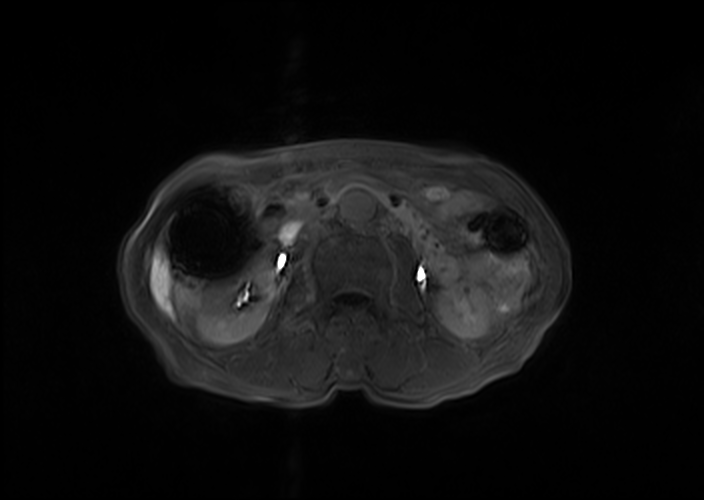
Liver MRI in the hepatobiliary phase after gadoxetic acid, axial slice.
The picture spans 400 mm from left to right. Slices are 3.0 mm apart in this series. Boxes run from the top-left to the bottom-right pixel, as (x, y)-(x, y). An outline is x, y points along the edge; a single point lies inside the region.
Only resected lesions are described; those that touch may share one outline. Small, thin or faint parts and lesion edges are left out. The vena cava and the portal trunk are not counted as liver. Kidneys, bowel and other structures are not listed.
Findings:
- Liver: outline (160, 242) (163, 242) (163, 245) (165, 246) (165, 253) (167, 254) (167, 261) (169, 262) (169, 277) (171, 278) (169, 303) (171, 304) (171, 309) (173, 310) (175, 317) (172, 317) (167, 311) (162, 309) (162, 306) (156, 301) (156, 298) (152, 293) (152, 288) (150, 287) (152, 260) (154, 259) (154, 254) (156, 253) (156, 246) (159, 246)
- Right back muscle group (paraspinal): (292, 362)
- Left back muscle group (paraspinal): outline (372, 332) (376, 342) (391, 338) (394, 332) (403, 332) (408, 338) (435, 340) (448, 348) (473, 354) (475, 365) (449, 383) (406, 391) (401, 385) (378, 381) (372, 373) (364, 351) (364, 336)